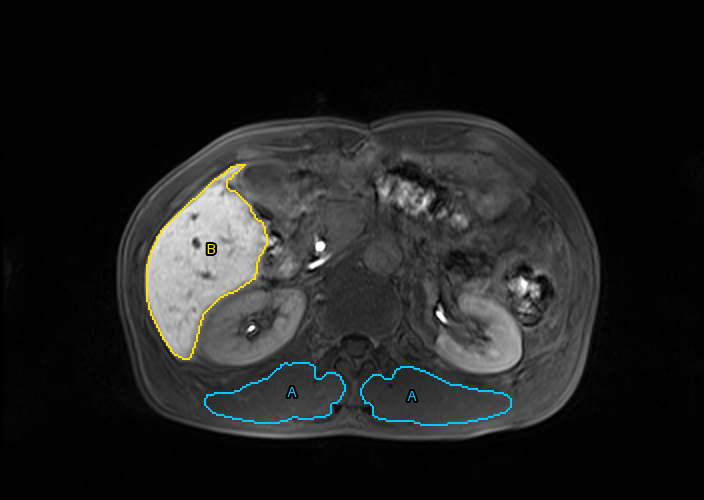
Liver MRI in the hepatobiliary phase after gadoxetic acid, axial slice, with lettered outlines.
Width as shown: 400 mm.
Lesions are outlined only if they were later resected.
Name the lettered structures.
A: paraspinal muscle group (erector spinae)
B: liver